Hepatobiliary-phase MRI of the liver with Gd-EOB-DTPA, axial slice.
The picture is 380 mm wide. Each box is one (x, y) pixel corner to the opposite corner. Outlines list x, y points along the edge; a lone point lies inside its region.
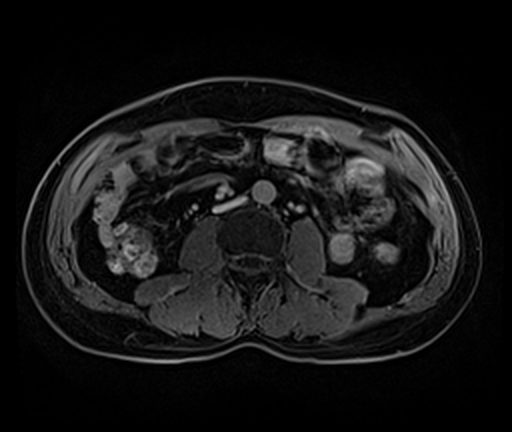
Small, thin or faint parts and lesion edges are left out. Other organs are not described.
Anatomy and findings:
- Right back muscle group (paraspinal): (150, 276) to (239, 337)
- Left back muscle group (paraspinal): (258, 284) to (349, 337)